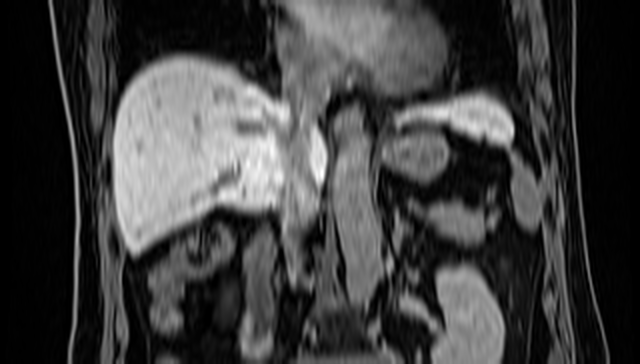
Hepatobiliary-phase MRI of the liver with Gd-EOB-DTPA, coronal reformatted image.
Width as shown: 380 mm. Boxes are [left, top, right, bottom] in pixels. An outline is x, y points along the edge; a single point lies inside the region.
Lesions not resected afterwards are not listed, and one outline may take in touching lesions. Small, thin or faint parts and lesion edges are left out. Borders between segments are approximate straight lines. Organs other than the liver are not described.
Segment 1 occupies outline 309,126 316,126 321,132 327,153 325,175 319,185 310,175 304,160 304,142. Segment 2: outline 471,91 486,91 505,107 513,127 508,146 497,146 495,141 479,141 476,135 460,130 450,120 398,119 400,112 409,106 452,101 455,96 468,96. Segment 5: outline 114,172 279,175 268,206 259,206 256,211 213,206 203,216 195,216 156,242 149,242 140,252 131,252 118,221. Segment 7 occupies outline 250,81 255,86 258,86 261,91 264,91 271,101 287,102 285,109 289,117 288,136 284,135 286,127 284,125 276,125 274,117 269,115 260,104 260,97 254,94. Segment 8 occupies outline 176,51 205,56 207,61 216,61 249,81 275,125 285,127 287,146 281,153 279,171 114,171 114,132 122,97 139,71 162,56 174,56.
No resected lesion lies on this slice.